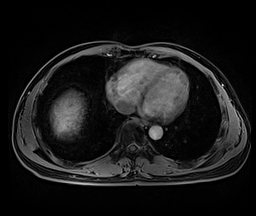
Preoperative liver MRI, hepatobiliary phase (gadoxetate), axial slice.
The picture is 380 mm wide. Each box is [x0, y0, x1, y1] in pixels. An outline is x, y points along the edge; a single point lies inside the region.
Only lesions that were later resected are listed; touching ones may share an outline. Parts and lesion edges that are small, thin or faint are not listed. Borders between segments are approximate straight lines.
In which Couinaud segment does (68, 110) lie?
Couinaud segment VIII.
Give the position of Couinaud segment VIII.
[51, 92, 84, 130].
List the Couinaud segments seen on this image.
Couinaud segments VII and VIII.
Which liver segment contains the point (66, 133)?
Couinaud segment VII.
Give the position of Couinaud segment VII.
Outline 79,123 80,123 80,124 78,130 70,138 63,139 59,137 56,133 56,131.
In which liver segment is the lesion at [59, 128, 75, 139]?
Couinaud segment VII.
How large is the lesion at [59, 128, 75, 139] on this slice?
About 27 mm.